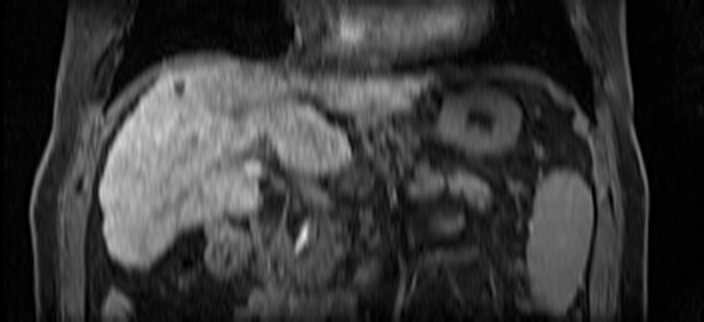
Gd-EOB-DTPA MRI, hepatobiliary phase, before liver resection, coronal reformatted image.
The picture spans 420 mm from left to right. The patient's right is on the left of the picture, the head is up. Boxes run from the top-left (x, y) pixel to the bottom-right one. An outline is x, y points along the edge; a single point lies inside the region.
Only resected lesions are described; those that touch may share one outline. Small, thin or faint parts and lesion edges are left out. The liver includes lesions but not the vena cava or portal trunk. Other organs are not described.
The liver occupies outline 187,60 274,70 297,91 378,86 389,75 432,75 433,84 420,95 331,96 373,101 358,110 306,95 303,104 345,137 346,165 299,175 268,130 245,135 227,147 225,164 242,171 257,162 255,209 187,220 150,266 127,266 102,230 108,147 158,76. The spleen lies at outline 551,176 576,176 583,182 589,197 585,260 579,267 573,295 564,306 542,305 532,290 528,265 538,192.
This slice passes through no resected lesion.